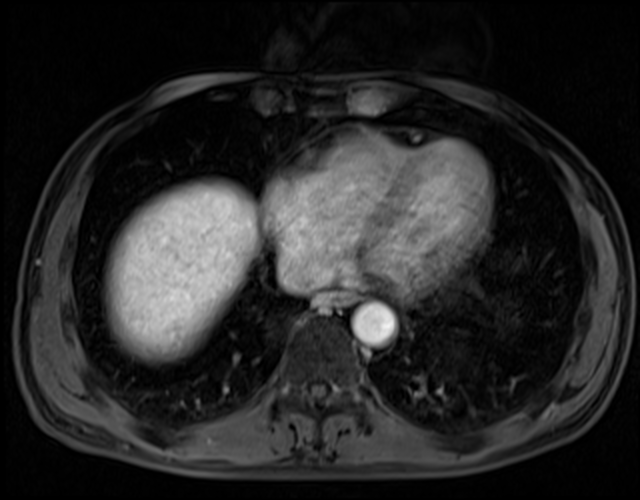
Hepatobiliary-phase MRI of the liver with Gd-EOB-DTPA, axial slice.
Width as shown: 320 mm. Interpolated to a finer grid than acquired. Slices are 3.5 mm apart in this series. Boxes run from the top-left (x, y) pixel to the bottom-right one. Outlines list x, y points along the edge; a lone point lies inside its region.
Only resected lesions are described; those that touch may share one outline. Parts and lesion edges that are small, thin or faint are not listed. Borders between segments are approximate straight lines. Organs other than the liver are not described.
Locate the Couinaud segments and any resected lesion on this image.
Segment 4 occupies outline 196,180 225,180 251,198 259,230 259,249 253,257 144,203 160,190 165,192. Segment 7 is seen at (106, 298) to (225, 349). Segment 8 is seen at outline 140,204 251,256 245,283 227,297 104,299 110,246 120,226.